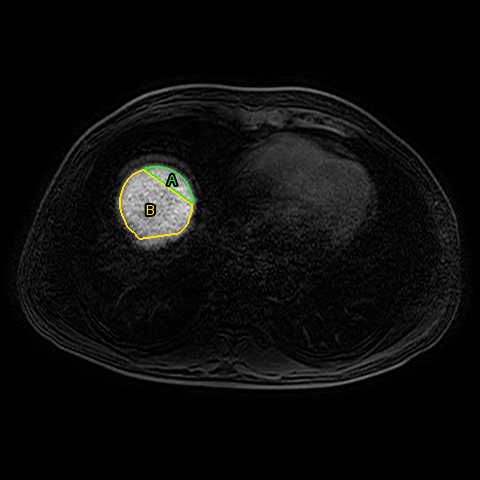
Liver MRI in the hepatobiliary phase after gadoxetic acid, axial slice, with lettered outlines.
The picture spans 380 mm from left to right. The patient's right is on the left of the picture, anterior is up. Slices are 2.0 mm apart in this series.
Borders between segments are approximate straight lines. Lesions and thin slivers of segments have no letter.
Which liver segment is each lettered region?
A: segment IV (left medial section)
B: segment VIII (right anterior section, superior)